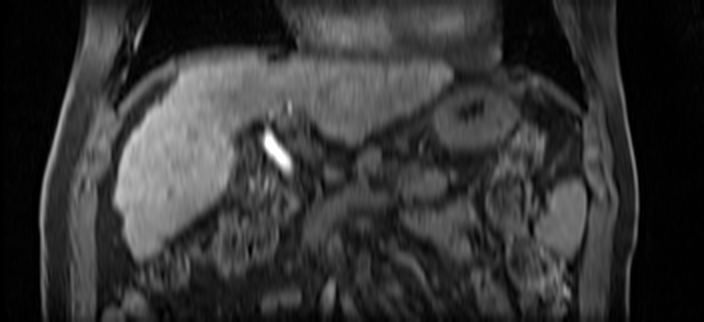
Liver MRI in the hepatobiliary phase after gadoxetic acid, coronal reformat.
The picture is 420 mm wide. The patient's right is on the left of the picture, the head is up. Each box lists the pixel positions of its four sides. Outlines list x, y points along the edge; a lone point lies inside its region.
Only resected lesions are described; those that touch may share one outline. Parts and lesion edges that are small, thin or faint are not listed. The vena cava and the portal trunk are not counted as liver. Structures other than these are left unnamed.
The liver occupies outline (219, 55) (262, 55) (272, 65) (448, 65) (453, 74) (434, 95) (358, 135) (325, 135) (304, 110) (296, 120) (251, 120) (231, 130) (235, 159) (225, 189) (208, 210) (159, 235) (159, 245) (139, 261) (114, 199) (120, 157) (134, 127) (184, 66). The spleen is seen at outline (569, 181) (583, 187) (585, 215) (575, 250) (563, 256) (561, 251) (553, 251) (548, 242) (542, 240) (538, 227) (546, 215) (552, 192) (557, 186) (566, 186).
This slice passes through no resected lesion.